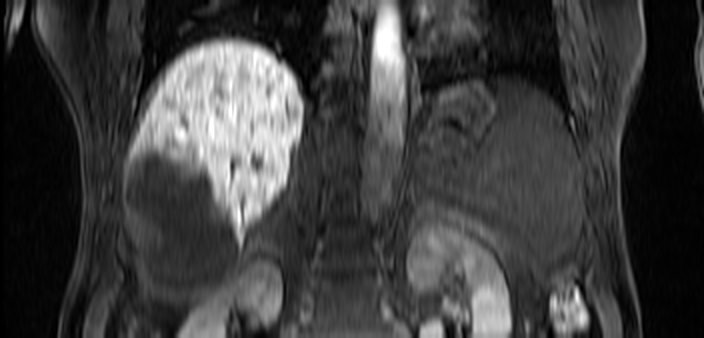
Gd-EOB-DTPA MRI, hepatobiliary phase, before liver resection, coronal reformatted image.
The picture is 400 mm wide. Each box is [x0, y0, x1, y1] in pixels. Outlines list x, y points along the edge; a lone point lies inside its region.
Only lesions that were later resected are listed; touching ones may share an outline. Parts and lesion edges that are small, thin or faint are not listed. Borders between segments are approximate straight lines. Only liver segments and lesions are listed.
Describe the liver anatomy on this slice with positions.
S6 occupies outline 291,147 293,167 287,175 287,188 245,233 241,262 233,265 230,279 201,284 184,300 153,300 150,295 138,294 140,244 124,204 130,148. S7: outline 201,42 258,42 261,48 269,48 277,58 289,64 303,96 298,142 292,142 290,147 130,147 172,64 179,58 192,58 200,51. Lesion: outline 142,143 161,143 172,158 206,169 211,204 229,217 237,233 241,262 233,265 231,278 195,284 184,300 138,294 144,289 140,233 124,199 124,180 128,159, in S6, longest diameter 93 mm here, darker than the surrounding parenchyma.